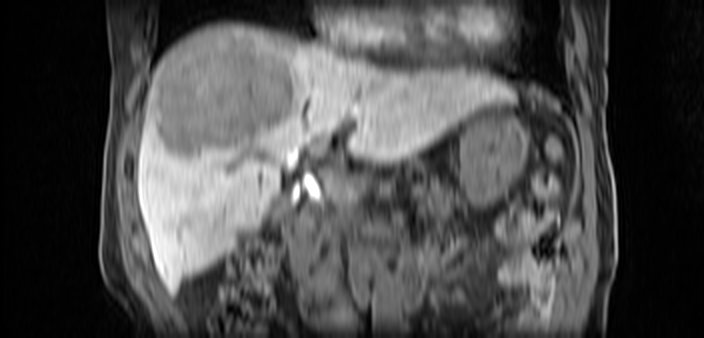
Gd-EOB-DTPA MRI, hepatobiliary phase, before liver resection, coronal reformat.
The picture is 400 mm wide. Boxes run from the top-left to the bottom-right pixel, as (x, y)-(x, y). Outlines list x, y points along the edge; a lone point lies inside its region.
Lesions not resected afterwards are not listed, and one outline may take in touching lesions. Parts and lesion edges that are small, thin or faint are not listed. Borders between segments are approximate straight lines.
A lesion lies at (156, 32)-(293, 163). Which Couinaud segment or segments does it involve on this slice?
Segment VIII.
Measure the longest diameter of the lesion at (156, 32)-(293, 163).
About 86 mm.
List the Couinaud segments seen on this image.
Segments II, III, IV, V and VIII.
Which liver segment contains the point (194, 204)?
Segment V.
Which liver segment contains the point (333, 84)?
Segment IV.